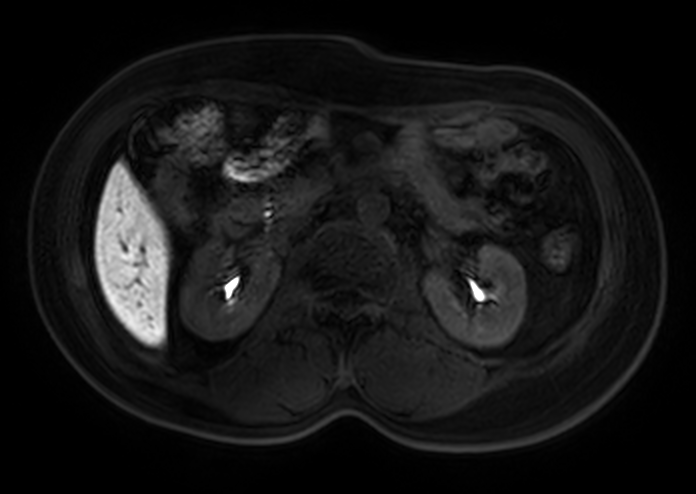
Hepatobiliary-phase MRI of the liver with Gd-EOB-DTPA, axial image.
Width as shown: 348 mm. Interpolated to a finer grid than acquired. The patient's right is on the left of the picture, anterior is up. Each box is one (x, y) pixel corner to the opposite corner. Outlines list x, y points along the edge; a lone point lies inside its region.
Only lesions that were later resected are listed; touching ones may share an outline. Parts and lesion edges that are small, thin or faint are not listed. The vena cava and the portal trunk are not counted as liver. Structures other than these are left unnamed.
{"liver": "outline 120,160 137,184 147,211 163,226 169,240 171,267 163,304 161,345 138,341 118,325 94,271 96,216 108,174", "right paraspinal muscle group": "outline 320,328 329,330 335,340 333,377 325,395 303,413 292,413 285,423 248,423 234,417 210,395 212,384 220,376 223,378 237,368 264,342 271,344 290,330 317,332", "left paraspinal muscle group": "outline 382,326 391,326 414,342 453,352 473,366 479,376 477,387 465,399 445,409 386,407 372,397 366,387 364,366 356,359 360,342"}